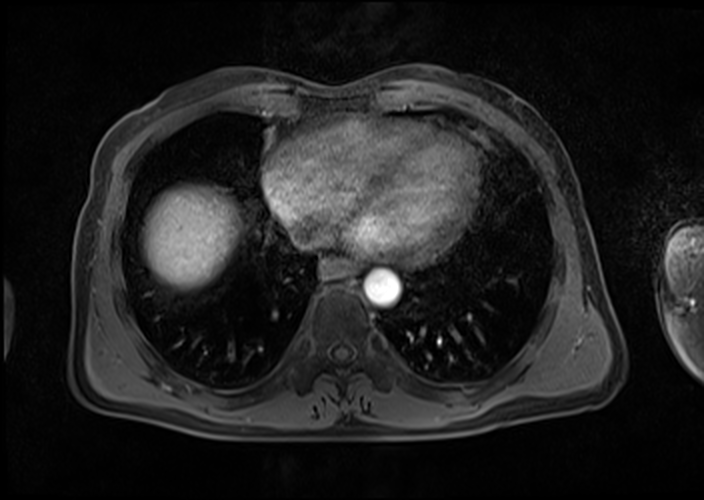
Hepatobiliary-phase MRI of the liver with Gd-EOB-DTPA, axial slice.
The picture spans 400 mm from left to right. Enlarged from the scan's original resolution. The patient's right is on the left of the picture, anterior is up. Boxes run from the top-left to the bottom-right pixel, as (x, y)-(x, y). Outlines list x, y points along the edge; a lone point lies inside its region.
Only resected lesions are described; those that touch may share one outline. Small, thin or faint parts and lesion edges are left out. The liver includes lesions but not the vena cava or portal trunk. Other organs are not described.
The liver is seen at (142, 184)-(237, 285).
This slice passes through no resected lesion.